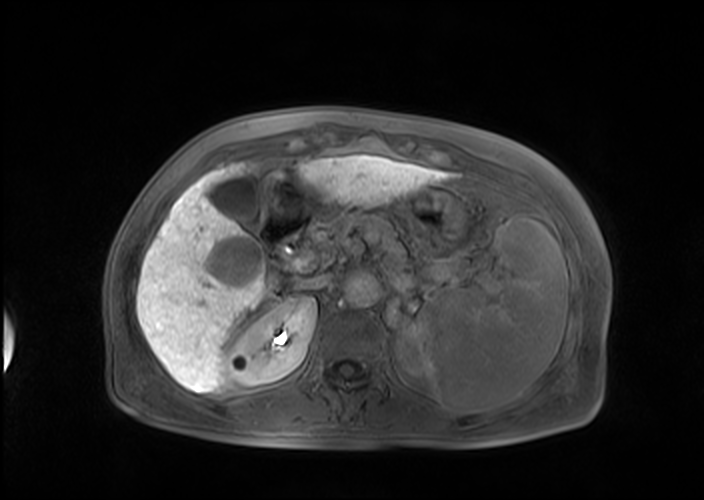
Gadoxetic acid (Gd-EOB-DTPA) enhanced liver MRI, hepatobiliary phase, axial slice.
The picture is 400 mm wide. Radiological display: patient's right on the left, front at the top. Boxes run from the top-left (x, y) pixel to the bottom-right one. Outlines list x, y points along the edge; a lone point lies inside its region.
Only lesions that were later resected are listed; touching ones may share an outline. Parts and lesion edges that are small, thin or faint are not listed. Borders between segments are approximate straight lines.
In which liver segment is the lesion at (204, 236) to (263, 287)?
Segment V.
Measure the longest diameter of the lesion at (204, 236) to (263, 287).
About 34 mm.
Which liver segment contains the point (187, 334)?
Segment VI.
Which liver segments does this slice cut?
Segments III, IV, V and VI.
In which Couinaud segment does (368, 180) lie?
Segment III.